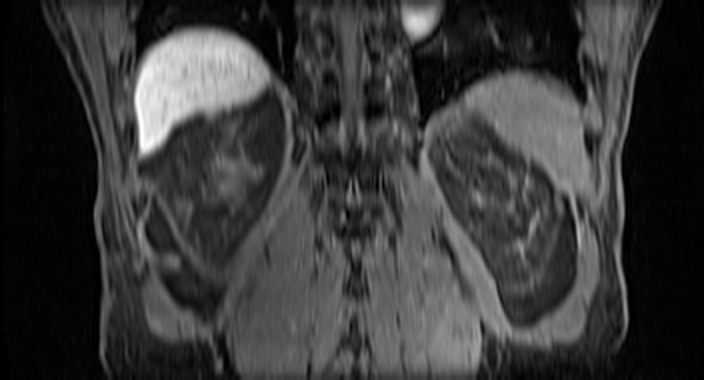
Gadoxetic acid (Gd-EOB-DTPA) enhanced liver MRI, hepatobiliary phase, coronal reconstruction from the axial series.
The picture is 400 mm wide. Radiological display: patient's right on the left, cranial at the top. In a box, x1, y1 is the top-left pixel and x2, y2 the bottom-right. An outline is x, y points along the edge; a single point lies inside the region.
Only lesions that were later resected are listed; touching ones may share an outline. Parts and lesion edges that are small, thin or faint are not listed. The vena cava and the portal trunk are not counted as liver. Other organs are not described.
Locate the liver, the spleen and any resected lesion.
The liver lies at outline 179,26 224,26 233,37 242,37 257,48 267,77 263,80 263,88 253,94 246,105 218,105 216,110 199,110 196,115 187,115 171,128 162,147 155,147 146,157 139,157 136,80 148,48 161,37 172,37. The spleen lies at outline 515,74 532,84 544,84 567,106 577,138 577,162 566,173 513,147 492,120 484,120 478,110 466,104 477,84 512,79.
No lesion that was later resected is cut by this slice.